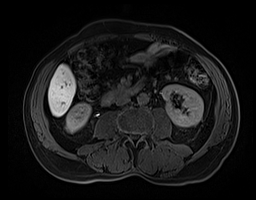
Liver MRI in the hepatobiliary phase after gadoxetic acid, axial slice.
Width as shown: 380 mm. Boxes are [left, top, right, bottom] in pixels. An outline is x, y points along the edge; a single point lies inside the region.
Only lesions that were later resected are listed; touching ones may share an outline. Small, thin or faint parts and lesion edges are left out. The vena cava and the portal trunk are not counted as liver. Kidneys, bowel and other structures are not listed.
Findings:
- Liver: [48, 65, 74, 115]
- Right back muscle group (paraspinal): [87, 143, 129, 172]
- Left back muscle group (paraspinal): [138, 144, 183, 176]
This slice passes through no resected lesion.